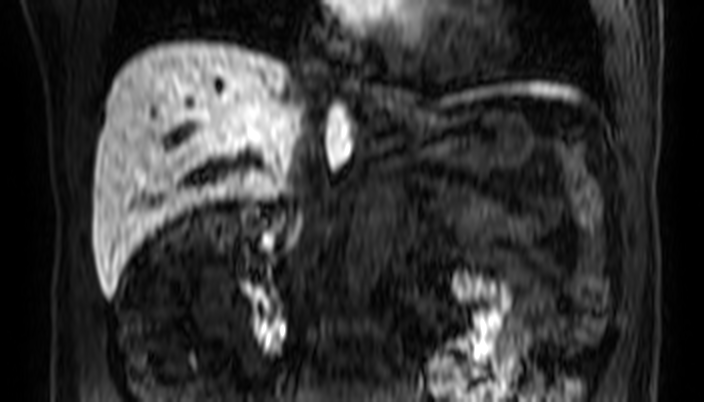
Gd-EOB-DTPA MRI, hepatobiliary phase, before liver resection, coronal reconstruction from the axial series.
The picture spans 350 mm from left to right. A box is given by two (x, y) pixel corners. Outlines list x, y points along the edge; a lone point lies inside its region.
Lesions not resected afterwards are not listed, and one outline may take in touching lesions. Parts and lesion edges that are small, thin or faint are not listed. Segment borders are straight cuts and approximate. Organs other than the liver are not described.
Segment 1: (324, 105)-(353, 168). Segment 5: outline (103, 132) (293, 133) (283, 161) (287, 174) (283, 195) (185, 204) (182, 216) (165, 222) (183, 227) (155, 228) (153, 236) (145, 236) (125, 258) (108, 296) (92, 240) (96, 157). Segment 8 lies at (104, 40)-(299, 132).
No resected lesion lies on this slice.